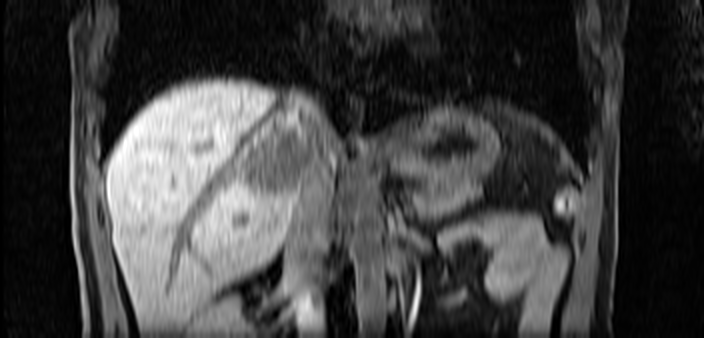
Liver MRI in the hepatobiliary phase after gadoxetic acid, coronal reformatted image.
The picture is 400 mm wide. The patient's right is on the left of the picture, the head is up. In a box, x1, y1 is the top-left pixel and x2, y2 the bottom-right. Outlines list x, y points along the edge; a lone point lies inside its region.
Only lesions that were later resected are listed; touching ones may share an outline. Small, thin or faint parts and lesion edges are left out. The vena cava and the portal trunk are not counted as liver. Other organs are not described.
The liver occupies x1=108 y1=79 x2=317 y2=337. Focal liver lesion: x1=240 y1=121 x2=317 y2=200, longest diameter 48 mm here, hypointense relative to the liver.